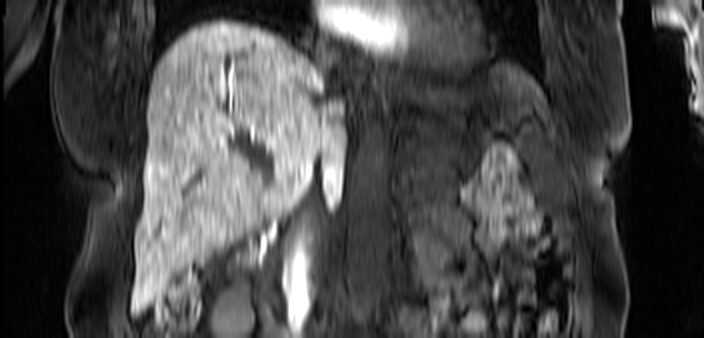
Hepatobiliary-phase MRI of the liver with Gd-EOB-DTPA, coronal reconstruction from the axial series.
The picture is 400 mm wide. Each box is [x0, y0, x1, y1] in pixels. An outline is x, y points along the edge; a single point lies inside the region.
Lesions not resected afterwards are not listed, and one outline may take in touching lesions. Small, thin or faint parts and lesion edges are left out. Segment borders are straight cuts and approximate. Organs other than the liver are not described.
Segment I: outline 327,100 347,101 341,117 347,133 345,178 343,180 341,199 336,210 328,209 320,183 322,178 320,172 322,162 320,157 322,151 320,147 322,141 320,122. Segment IV is seen at outline 282,37 287,42 290,42 293,48 301,48 305,56 311,59 315,72 321,75 325,85 324,89 318,88 310,73 300,72 298,59 290,51 289,47 282,46. Segment V lies at outline 307,163 313,164 313,178 303,199 286,216 272,216 264,226 237,231 221,252 177,268 169,283 155,291 147,310 140,316 132,315 134,233 144,204 144,164. Segment VIII is seen at outline 215,16 270,26 297,59 299,72 310,74 323,90 313,101 321,117 313,125 321,141 305,143 301,157 306,163 144,163 148,96 158,59 181,32.